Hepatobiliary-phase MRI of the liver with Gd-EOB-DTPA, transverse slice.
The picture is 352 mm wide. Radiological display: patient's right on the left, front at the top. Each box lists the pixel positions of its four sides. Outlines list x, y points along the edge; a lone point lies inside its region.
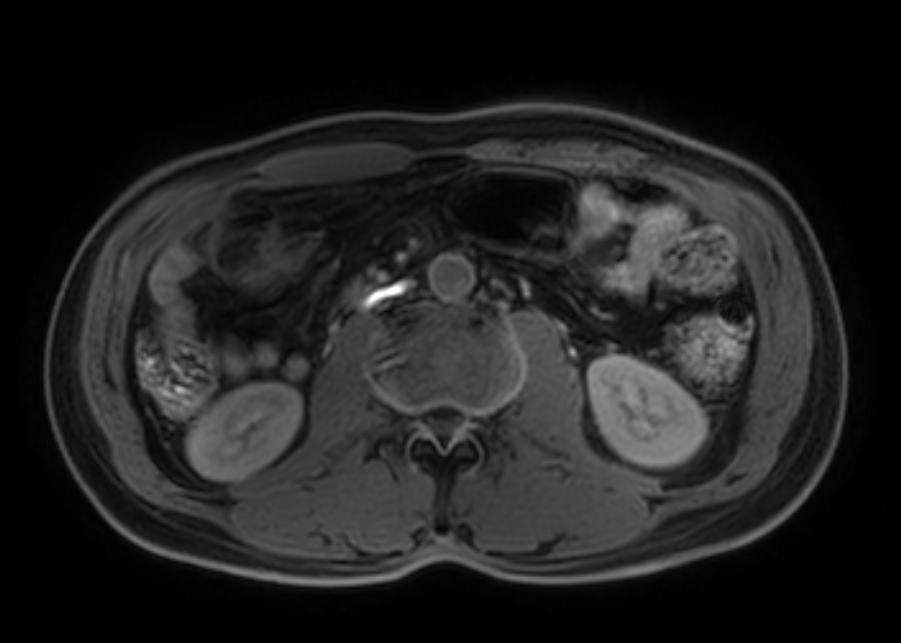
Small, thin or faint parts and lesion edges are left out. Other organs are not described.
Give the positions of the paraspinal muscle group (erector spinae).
Right paraspinal muscle group (erector spinae): outline (374, 461) (416, 469) (435, 483) (429, 527) (413, 531) (408, 548) (369, 550) (348, 541) (345, 547) (352, 555) (299, 554) (254, 540) (234, 519) (242, 498) (305, 488). The left paraspinal muscle group (erector spinae) occupies outline (512, 462) (634, 494) (646, 506) (642, 524) (614, 545) (568, 556) (552, 553) (568, 536) (565, 530) (540, 540) (533, 549) (479, 547) (474, 543) (476, 529) (458, 510) (460, 481) (479, 467).